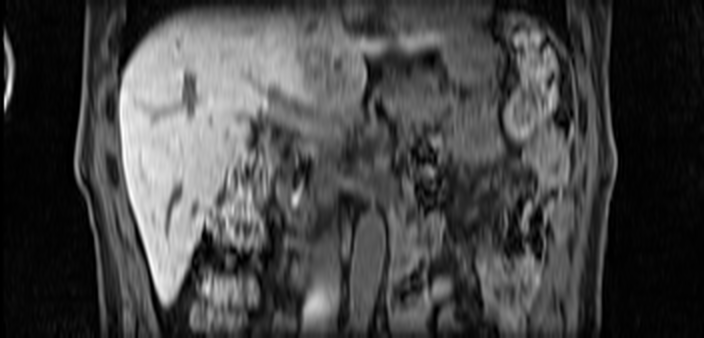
Liver MRI in the hepatobiliary phase after gadoxetic acid, coronal reformatted image.
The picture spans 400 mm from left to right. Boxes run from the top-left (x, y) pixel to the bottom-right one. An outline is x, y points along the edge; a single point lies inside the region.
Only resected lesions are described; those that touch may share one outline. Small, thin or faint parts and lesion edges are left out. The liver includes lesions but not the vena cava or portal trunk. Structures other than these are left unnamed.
The liver lies at outline 180,11 287,11 299,37 336,32 350,37 354,47 357,42 385,46 378,57 359,54 365,64 360,105 305,115 306,105 287,99 271,112 271,120 251,122 245,151 233,159 185,260 177,299 161,305 128,199 118,101 122,75 136,48 155,26 and point (415, 44). The liver lesion occupies (294, 32) to (361, 105), longest diameter 49 mm here, darker than the surrounding parenchyma.